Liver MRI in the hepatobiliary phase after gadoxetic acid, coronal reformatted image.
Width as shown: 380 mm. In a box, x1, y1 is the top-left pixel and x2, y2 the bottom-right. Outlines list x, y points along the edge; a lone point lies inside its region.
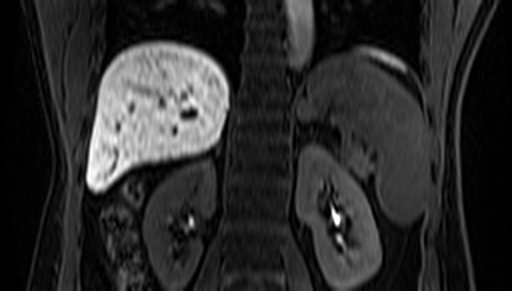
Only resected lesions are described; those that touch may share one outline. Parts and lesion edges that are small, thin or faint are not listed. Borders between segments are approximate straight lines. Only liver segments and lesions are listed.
Segment 2 occupies outline 366,49 379,49 381,53 387,53 389,57 395,57 395,59 399,61 401,65 403,65 403,67 397,68 395,64 389,64 387,60 381,60 379,56 373,56 372,53 367,52. Segment 6 occupies x1=86 y1=105 x2=227 y2=189. Segment 7 occupies x1=98 y1=40 x2=227 y2=104.